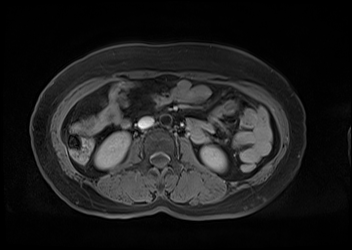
Gd-EOB-DTPA MRI, hepatobiliary phase, before liver resection, transverse slice.
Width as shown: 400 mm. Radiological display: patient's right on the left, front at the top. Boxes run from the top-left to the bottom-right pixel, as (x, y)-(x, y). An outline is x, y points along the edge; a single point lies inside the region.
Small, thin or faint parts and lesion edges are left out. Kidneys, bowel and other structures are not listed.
The right paraspinal muscle group (erector spinae) is seen at (98, 172)-(155, 202). The left paraspinal muscle group (erector spinae) occupies (166, 171)-(226, 203).